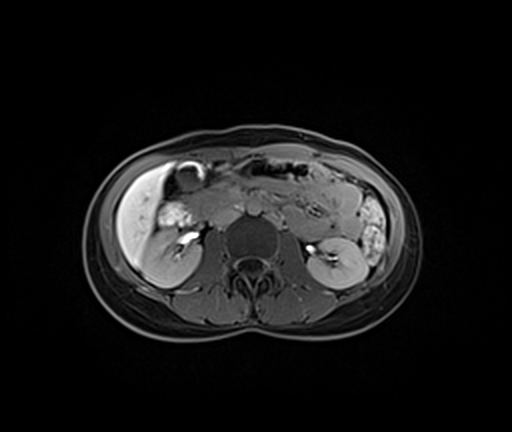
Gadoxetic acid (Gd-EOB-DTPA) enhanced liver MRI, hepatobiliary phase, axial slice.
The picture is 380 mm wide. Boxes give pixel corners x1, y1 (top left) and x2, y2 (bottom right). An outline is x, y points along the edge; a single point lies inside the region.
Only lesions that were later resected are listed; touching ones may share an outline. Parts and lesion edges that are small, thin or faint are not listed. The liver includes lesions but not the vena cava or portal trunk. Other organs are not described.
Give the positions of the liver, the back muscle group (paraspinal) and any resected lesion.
The liver lies at outline 162,166 165,166 167,171 161,182 161,195 153,212 151,229 143,246 139,265 136,267 128,261 120,245 118,208 130,186 142,174. The right back muscle group (paraspinal) occupies outline 210,282 216,286 223,286 223,293 228,300 239,294 247,302 247,319 233,323 214,323 204,317 203,323 198,323 188,321 176,313 172,307 174,294 199,292. The left back muscle group (paraspinal) is seen at outline 284,288 333,292 335,294 335,307 327,315 313,321 306,321 304,317 301,321 292,321 291,323 264,323 262,321 262,300 264,296 279,298 280,292.
No lesion that was later resected is cut by this slice.